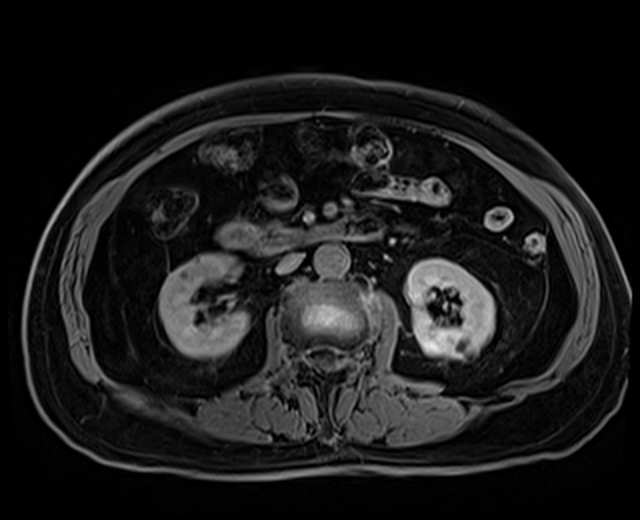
Liver MRI in the hepatobiliary phase after gadoxetic acid, axial slice.
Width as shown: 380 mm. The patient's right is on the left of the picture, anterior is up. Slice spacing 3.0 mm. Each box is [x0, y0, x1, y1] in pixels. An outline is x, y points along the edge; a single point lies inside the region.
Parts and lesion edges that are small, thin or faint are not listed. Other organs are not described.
Anatomy and findings:
- Right back muscle group (paraspinal): [198, 388, 319, 441]
- Left back muscle group (paraspinal): [336, 388, 463, 445]